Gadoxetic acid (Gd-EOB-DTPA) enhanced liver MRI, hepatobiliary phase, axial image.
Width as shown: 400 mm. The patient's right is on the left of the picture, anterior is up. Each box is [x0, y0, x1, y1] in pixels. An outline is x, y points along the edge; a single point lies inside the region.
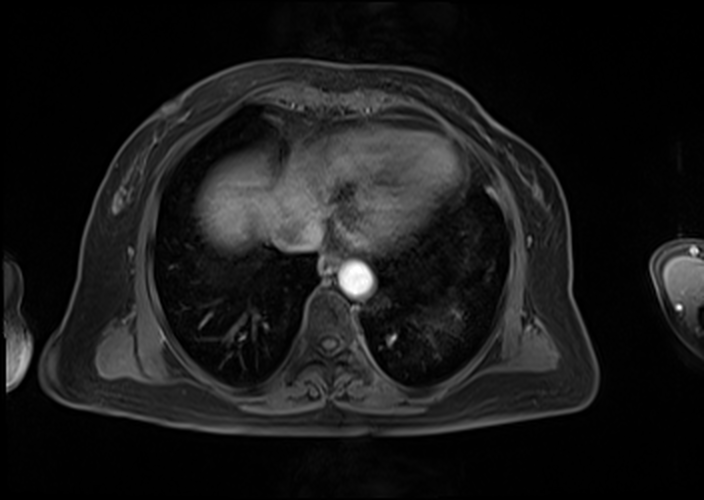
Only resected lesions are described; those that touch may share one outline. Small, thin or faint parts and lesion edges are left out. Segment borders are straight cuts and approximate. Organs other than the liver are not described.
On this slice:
- Segment IV: (243, 180)
- Segment VIII: (225, 211)
No resected lesion lies on this slice.